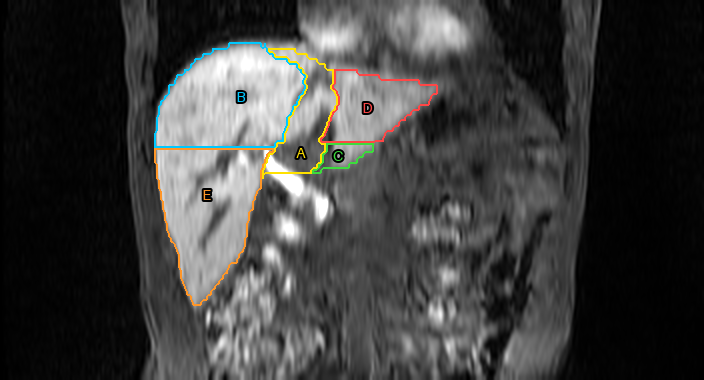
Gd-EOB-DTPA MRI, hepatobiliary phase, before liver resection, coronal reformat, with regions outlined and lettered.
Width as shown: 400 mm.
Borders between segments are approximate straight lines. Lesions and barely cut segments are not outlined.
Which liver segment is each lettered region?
A: segment 4
B: segment 8
C: segment 3
D: segment 2
E: segment 5